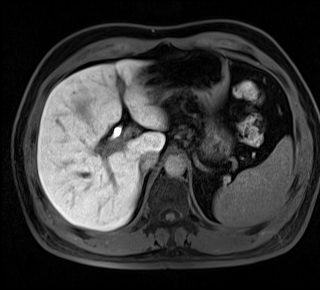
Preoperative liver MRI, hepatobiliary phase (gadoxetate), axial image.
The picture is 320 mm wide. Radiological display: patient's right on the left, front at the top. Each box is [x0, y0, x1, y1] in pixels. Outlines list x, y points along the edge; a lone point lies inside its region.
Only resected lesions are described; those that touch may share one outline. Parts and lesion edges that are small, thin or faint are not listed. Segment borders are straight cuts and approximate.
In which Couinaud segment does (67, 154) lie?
Segment 5.
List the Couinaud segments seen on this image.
Segments 1, 3, 4, 5 and 6.
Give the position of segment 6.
Outline 136,168 138,178 132,210 123,224 111,229 101,230 72,223 54,206 45,191 47,189.
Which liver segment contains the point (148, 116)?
Segment 3.
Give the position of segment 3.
Outline 122,60 136,60 144,63 133,73 131,81 141,89 148,104 158,111 162,120 160,128 154,129 145,126 132,115 125,101 128,85 124,77 117,71 115,65.